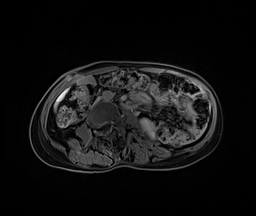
Liver MRI in the hepatobiliary phase after gadoxetic acid, axial slice.
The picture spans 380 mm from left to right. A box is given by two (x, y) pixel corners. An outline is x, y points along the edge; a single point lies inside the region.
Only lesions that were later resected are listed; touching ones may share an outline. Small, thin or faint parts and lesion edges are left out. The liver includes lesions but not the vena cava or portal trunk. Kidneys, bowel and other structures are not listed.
{"right paraspinal muscle group": "outline (99, 145) (107, 146) (110, 149) (112, 157) (109, 158) (112, 159) (112, 162) (109, 165) (97, 163) (84, 165) (69, 159) (70, 150) (82, 151) (85, 154) (92, 150) (93, 153) (97, 151) (101, 154)", "left paraspinal muscle group": "outline (130, 132) (152, 143) (153, 146) (165, 148) (171, 154) (159, 161) (152, 161) (152, 158) (156, 156) (151, 154) (147, 162) (136, 163) (134, 162) (135, 153) (131, 149) (128, 156) (124, 159) (122, 150) (127, 143) (127, 134)"}
No resected lesion lies on this slice.